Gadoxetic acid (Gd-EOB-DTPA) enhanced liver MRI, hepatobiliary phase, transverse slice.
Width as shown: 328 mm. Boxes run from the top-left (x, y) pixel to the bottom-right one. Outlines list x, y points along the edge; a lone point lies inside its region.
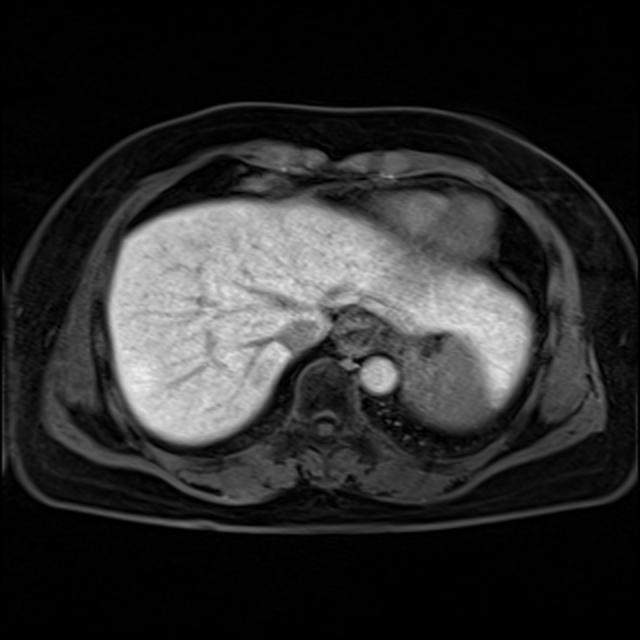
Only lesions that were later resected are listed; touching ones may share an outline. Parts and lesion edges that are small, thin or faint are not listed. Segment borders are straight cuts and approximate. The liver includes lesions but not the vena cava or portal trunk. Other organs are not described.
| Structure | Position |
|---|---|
| liver | (108, 198) to (533, 443) |
| spleen | (408, 342) to (487, 423) |
This slice passes through no resected lesion.